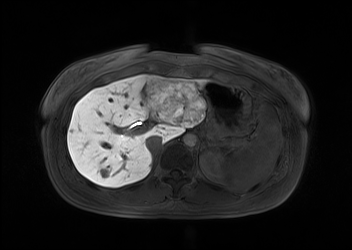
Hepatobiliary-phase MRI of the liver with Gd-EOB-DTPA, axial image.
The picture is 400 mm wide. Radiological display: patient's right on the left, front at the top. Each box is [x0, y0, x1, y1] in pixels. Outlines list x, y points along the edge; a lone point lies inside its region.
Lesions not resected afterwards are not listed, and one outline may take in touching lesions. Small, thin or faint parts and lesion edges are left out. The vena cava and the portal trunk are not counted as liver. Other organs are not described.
Liver: outline 136,75 207,79 207,82 199,90 207,104 206,113 199,124 192,128 185,127 184,131 164,143 162,143 160,135 151,135 145,139 145,146 151,155 151,168 144,177 119,187 103,186 83,176 71,158 67,146 67,134 72,113 76,104 91,90. Spleen: outline 265,108 271,109 279,133 275,162 269,173 259,181 245,187 234,186 226,167 252,152 261,125 260,112. The hepatic lesion is seen at outline 159,79 170,79 182,84 191,83 198,88 207,104 206,113 199,124 192,128 188,128 160,121 154,117 152,113 153,107 149,98 149,88 154,80, 72 mm across on this slice.